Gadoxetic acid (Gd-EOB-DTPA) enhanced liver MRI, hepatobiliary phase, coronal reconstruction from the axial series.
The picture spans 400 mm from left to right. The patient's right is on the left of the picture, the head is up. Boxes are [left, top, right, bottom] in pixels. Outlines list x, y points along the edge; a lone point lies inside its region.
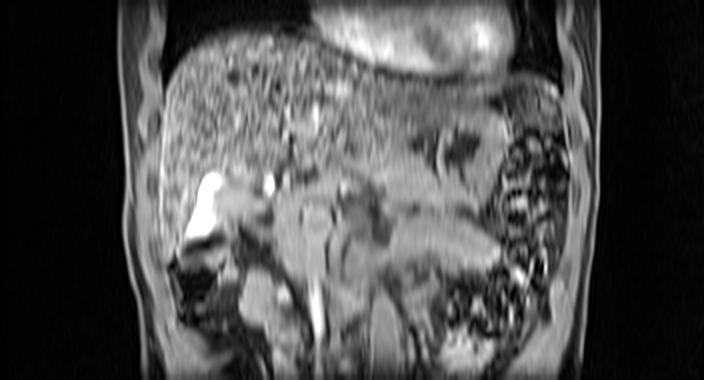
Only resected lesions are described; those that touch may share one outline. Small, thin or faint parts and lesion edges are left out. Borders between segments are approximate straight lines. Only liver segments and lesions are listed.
Couinaud segment II is seen at [314, 53, 451, 126]. Couinaud segment III lies at [302, 126, 419, 168]. Couinaud segment IV lies at (273, 90). Couinaud segment V: [158, 132, 207, 257]. Couinaud segment VIII: outline 197,42 209,43 209,83 222,84 223,88 209,91 209,114 195,117 197,131 162,131 160,117 166,109 166,91 172,83 176,64 184,63 186,54 196,51. The liver lesion occupies outline 223,169 255,175 245,193 261,201 267,215 258,221 243,221 234,205 222,204 218,196 240,178 238,173 223,173, located in Couinaud segment IV, measuring 36 mm on this slice.